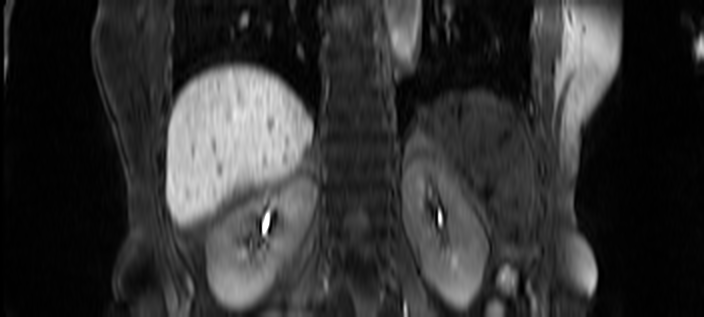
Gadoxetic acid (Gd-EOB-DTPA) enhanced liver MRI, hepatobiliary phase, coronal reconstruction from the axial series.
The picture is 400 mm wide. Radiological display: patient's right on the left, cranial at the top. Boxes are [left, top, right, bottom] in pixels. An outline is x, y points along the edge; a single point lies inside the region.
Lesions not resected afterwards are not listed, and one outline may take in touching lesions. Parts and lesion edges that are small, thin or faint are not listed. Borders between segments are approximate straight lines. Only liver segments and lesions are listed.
Segment VI (right posterior section, inferior) is seen at outline 170,127 311,127 311,135 301,157 284,179 259,179 256,184 241,184 226,200 219,202 216,210 203,210 194,221 183,226 166,204. Segment VII (right posterior section, superior): outline 211,69 260,69 263,74 272,74 299,101 311,126 170,126 178,96 193,79 208,74.
No resected lesion lies on this slice.